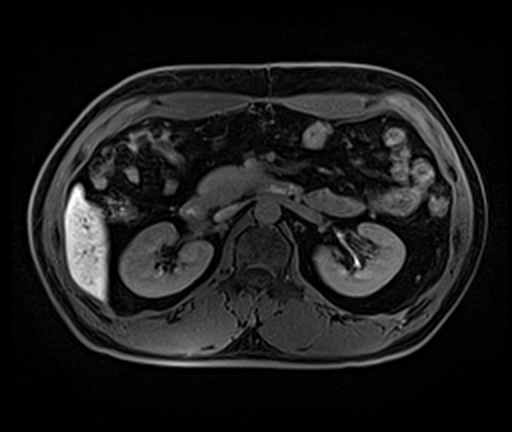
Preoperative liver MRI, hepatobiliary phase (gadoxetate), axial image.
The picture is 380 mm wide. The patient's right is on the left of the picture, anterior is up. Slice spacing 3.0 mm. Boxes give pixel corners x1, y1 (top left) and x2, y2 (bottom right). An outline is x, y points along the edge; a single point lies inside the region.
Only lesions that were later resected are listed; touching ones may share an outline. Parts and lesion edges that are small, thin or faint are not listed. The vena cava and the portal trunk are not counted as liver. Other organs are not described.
Findings:
- Liver: outline 74,188 81,190 85,203 95,210 103,228 103,241 105,242 105,297 103,299 92,295 81,285 78,285 68,267 66,210
- Right paraspinal muscle group (erector spinae): outline 208,292 225,294 223,307 228,310 232,298 251,294 249,317 245,321 236,317 239,331 223,343 202,345 191,351 158,349 132,339 124,331 124,326 134,320 179,322 178,314
- Left paraspinal muscle group (erector spinae): outline 264,298 297,298 315,306 330,326 365,322 385,333 377,343 345,353 308,353 311,341 297,351 282,351 260,333
No resected lesion lies on this slice.